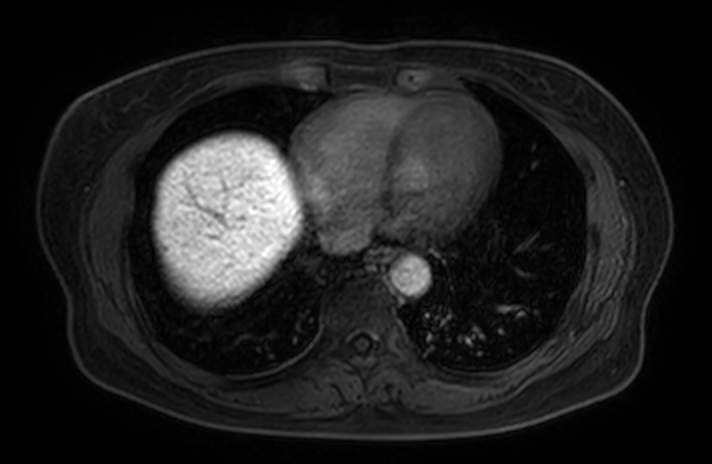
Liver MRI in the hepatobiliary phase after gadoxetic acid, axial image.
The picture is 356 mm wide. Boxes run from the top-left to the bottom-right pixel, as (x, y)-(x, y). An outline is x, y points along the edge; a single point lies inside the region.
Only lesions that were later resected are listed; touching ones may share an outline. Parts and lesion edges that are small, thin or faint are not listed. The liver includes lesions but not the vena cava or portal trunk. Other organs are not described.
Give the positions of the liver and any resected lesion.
The liver is seen at (156, 136)-(299, 303).
No lesion that was later resected is cut by this slice.